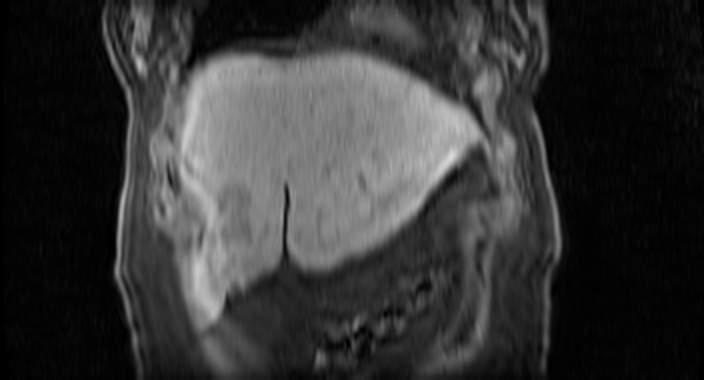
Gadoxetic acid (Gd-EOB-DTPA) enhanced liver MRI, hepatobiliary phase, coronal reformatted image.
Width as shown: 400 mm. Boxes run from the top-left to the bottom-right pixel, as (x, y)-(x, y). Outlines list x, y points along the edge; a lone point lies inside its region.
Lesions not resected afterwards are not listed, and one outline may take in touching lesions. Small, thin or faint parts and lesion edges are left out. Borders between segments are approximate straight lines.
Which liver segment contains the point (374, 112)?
Segment 2.
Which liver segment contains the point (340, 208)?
Segment 3.
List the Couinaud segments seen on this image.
Segments 2, 3, 4, 5 and 8.
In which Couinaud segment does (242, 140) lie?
Segment 4.
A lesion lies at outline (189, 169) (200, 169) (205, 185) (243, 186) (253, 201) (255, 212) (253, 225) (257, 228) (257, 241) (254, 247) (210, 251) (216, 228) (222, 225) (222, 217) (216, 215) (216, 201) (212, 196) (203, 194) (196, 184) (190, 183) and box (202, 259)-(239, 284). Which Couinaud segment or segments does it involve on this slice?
Segment 4.